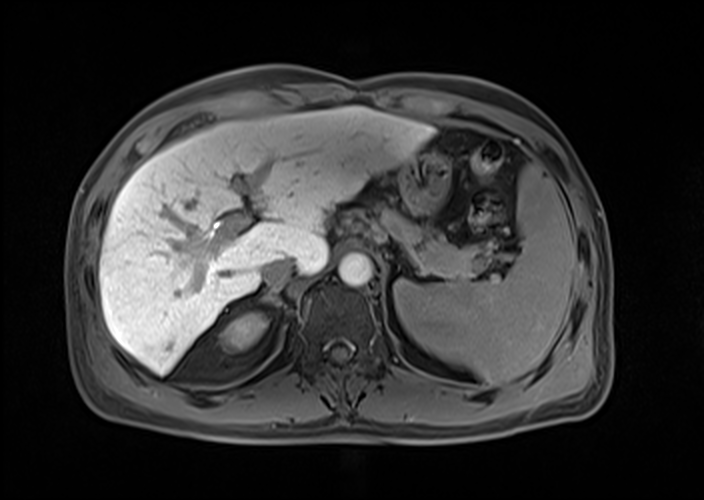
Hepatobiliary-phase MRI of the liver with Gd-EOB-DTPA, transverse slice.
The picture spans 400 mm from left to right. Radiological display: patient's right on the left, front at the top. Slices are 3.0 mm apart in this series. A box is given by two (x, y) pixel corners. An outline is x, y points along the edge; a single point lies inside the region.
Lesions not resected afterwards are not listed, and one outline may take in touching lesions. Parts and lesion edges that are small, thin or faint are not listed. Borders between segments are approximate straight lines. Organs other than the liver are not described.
Segment 1 lies at outline (260, 222) (281, 222) (325, 234) (327, 263) (313, 275) (298, 275) (295, 257) (262, 263) (248, 237) (248, 232). Segment 3 is seen at (224, 106)-(435, 233). Segment 4: outline (224, 122) (241, 168) (231, 176) (231, 187) (239, 196) (241, 207) (226, 209) (216, 215) (185, 191) (142, 167) (162, 148). Segment 5 is seen at outline (140, 168) (185, 192) (215, 214) (217, 225) (224, 234) (247, 232) (261, 263) (257, 267) (235, 269) (100, 277) (100, 252) (108, 216) (118, 194). Segment 6 is seen at (100, 268)-(259, 375).